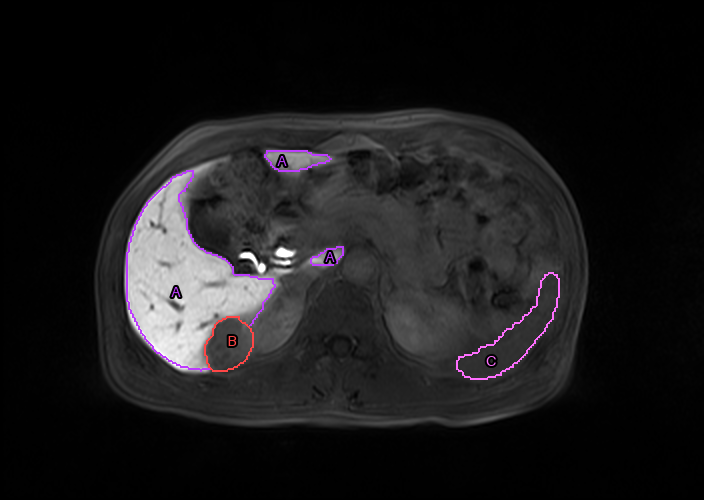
Liver MRI in the hepatobiliary phase after gadoxetic acid, axial image, with regions outlined and lettered.
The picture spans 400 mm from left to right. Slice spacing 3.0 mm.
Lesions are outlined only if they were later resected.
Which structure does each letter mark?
A: liver
B: lesion (later resected)
C: spleen